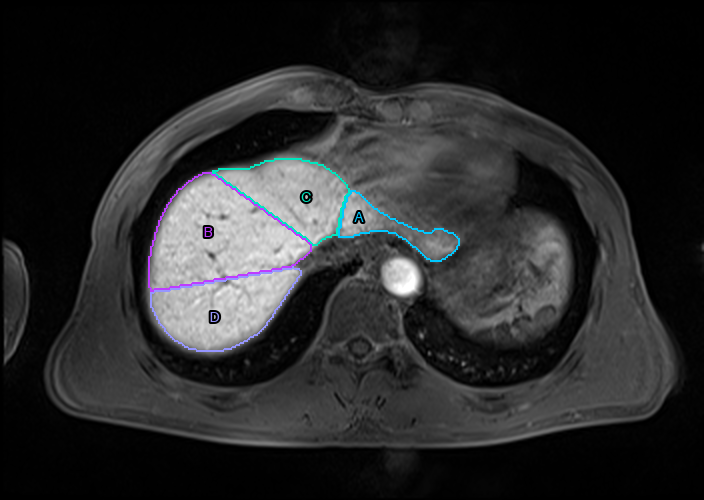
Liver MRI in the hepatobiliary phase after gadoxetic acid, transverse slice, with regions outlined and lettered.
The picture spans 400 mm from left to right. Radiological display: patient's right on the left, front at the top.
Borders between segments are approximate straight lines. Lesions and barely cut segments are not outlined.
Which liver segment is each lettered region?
A: segment 2
B: segment 8
C: segment 4
D: segment 7